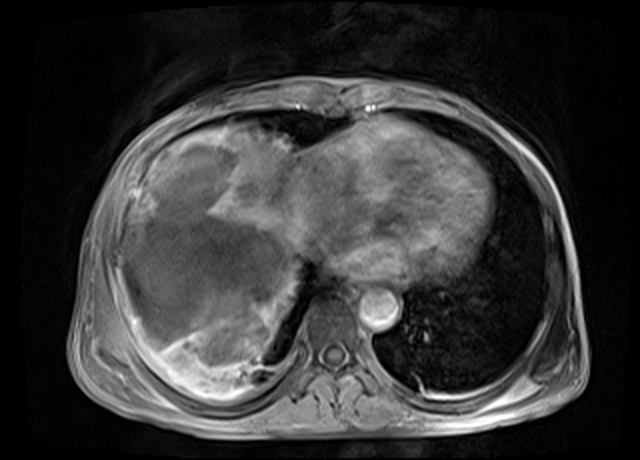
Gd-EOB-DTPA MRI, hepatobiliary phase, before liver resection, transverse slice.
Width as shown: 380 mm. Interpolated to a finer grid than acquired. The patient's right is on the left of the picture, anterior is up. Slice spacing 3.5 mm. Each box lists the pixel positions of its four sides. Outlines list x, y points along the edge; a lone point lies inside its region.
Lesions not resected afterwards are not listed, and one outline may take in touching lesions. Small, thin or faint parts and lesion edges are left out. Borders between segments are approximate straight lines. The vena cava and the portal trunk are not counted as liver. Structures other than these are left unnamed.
On this slice:
- Liver: outline (244, 126) (255, 126) (266, 136) (281, 134) (291, 144) (291, 159) (303, 170) (305, 182) (309, 214) (307, 247) (297, 272) (297, 297) (263, 350) (261, 369) (235, 395) (200, 397) (170, 377) (130, 333) (114, 291) (116, 226) (126, 194) (162, 150) (171, 148) (186, 136)
- Hepatic lesion: outline (244, 126) (262, 136) (281, 134) (291, 144) (281, 221) (301, 264) (299, 289) (255, 377) (235, 395) (200, 397) (130, 333) (114, 291) (116, 226) (126, 194) (162, 150) (183, 152) (190, 140) (215, 144); in Couinaud segment VII, extending into Couinaud segment VIII; 164 mm across on this slice